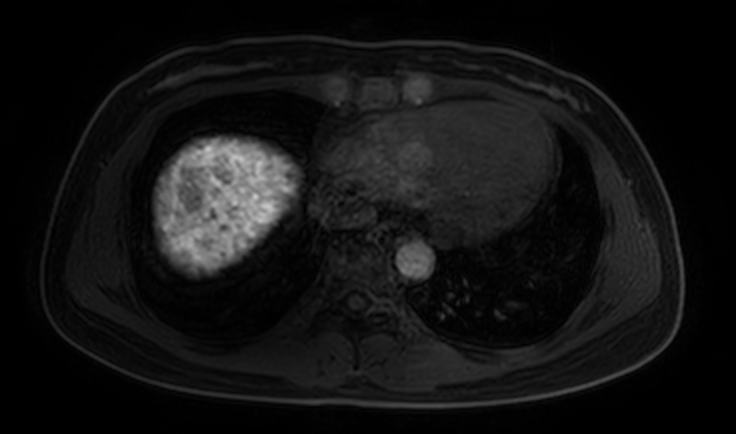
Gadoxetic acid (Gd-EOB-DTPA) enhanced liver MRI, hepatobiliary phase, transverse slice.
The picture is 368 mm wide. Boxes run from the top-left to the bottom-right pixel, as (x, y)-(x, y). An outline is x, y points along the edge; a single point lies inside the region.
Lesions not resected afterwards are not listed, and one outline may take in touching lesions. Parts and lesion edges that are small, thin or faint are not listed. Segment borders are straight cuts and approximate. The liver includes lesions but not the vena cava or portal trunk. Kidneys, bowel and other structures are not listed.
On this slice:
- Liver: outline (210, 140) (245, 140) (275, 150) (293, 166) (295, 189) (289, 207) (257, 247) (235, 263) (200, 271) (168, 259) (156, 233) (156, 192) (164, 172) (184, 150)